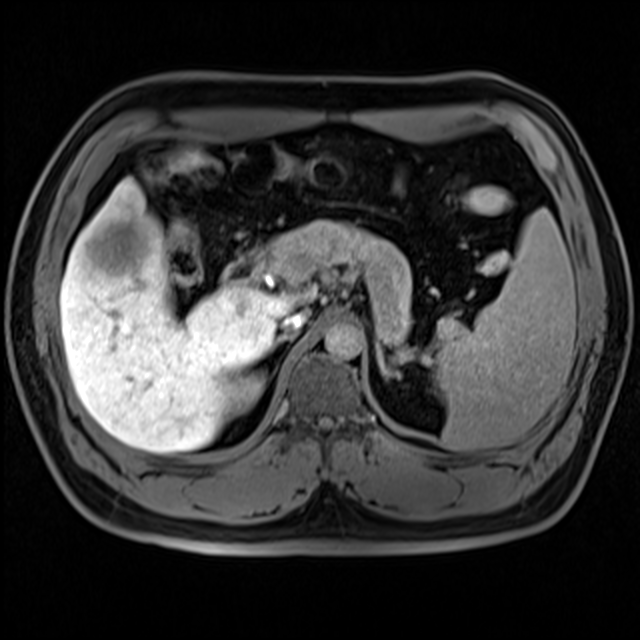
Gadoxetic acid (Gd-EOB-DTPA) enhanced liver MRI, hepatobiliary phase, transverse slice.
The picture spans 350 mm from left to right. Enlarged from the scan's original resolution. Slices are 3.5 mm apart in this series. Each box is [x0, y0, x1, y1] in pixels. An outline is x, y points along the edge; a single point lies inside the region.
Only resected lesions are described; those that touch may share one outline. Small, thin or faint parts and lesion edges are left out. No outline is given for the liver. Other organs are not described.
Spleen: [438, 210, 573, 447]. Right paraspinal musculature: [138, 442, 317, 523]. The left paraspinal musculature is seen at [334, 442, 517, 519]. The lesion occupies [78, 190, 155, 293], longest diameter 58 mm here.